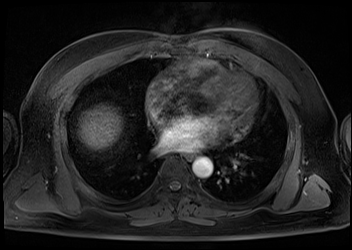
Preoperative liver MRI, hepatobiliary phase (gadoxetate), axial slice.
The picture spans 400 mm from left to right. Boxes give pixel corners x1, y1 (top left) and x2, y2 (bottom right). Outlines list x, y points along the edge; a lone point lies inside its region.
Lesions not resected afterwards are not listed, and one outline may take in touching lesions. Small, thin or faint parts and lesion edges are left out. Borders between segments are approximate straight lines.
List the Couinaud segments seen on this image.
Segment VIII.
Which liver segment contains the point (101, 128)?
Segment VIII.